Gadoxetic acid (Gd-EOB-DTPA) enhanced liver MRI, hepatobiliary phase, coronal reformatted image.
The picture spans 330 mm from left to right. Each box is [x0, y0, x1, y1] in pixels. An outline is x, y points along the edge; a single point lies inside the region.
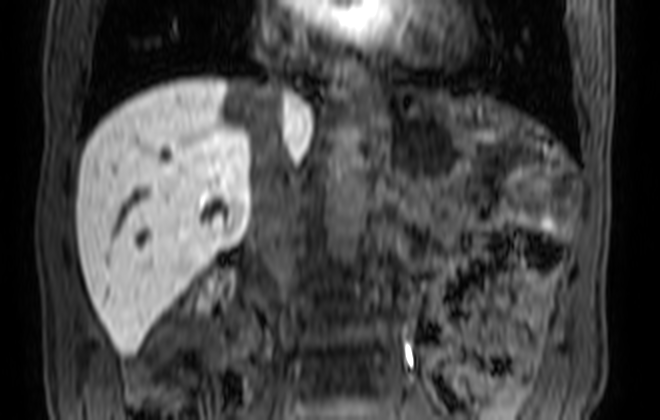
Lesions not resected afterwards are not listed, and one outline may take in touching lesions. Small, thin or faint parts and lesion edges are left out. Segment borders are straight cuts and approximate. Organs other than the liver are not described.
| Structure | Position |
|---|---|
| segment I | [280, 92, 313, 163] |
| segment V | [76, 180, 249, 355] |
| segment VIII | [80, 76, 249, 179] |
No resected lesion lies on this slice.